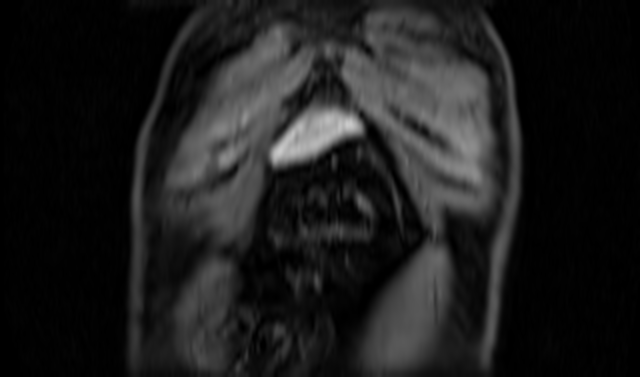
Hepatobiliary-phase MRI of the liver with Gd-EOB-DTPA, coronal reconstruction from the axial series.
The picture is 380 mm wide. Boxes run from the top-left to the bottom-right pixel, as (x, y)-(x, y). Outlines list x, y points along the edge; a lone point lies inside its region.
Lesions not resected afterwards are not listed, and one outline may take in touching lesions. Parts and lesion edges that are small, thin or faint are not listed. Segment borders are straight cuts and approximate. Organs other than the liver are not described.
Segment 2: outline (307, 106) (336, 106) (339, 112) (354, 112) (357, 118) (363, 119) (363, 123) (297, 123) (296, 119) (302, 116). Segment 3 lies at outline (295, 123) (363, 124) (363, 128) (356, 140) (339, 140) (336, 146) (329, 148) (324, 158) (311, 158) (308, 164) (297, 164) (294, 170) (275, 170) (272, 160) (266, 157) (268, 142) (281, 130) (290, 130).